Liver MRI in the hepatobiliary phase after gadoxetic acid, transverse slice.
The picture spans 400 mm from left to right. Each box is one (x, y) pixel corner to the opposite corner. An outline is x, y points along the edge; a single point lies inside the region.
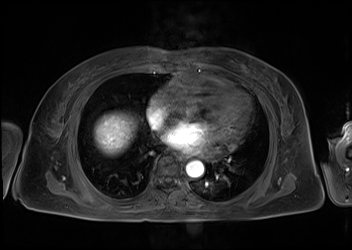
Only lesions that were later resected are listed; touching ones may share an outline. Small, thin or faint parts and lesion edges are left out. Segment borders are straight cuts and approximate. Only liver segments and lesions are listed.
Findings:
- S4: outline 114,108 126,108 135,115 138,123 137,135 99,116 102,113
- S7: outline 133,141 133,142 129,148 116,155 103,154 98,149 100,148 105,148 106,147 114,146 115,145 129,143
- S8: outline 98,116 136,136 134,140 97,148 93,137 93,130
No resected lesion lies on this slice.